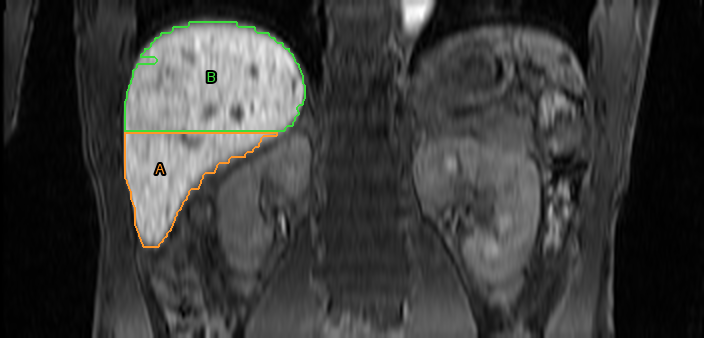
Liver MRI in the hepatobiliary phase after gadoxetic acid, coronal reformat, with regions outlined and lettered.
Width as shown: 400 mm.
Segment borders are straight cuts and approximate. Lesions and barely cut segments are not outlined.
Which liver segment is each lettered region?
A: segment VI
B: segment VII